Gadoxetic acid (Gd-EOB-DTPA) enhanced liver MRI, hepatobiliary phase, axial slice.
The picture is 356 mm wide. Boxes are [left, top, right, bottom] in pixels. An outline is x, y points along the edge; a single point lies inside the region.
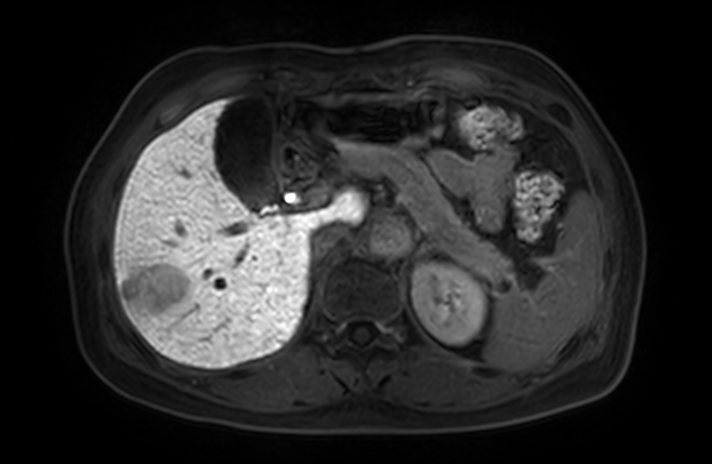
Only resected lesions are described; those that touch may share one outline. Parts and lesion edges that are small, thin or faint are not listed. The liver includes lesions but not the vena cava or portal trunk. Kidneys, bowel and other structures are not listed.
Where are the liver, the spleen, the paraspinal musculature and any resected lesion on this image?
The liver occupies outline 216,102 221,102 221,109 213,130 215,167 225,187 248,212 260,218 317,214 344,192 355,192 365,207 359,221 318,221 309,230 301,315 291,335 277,349 225,367 202,367 164,355 134,325 120,293 114,238 120,202 142,152 190,114. The spleen lies at outline 578,196 591,202 597,224 595,287 591,288 583,317 559,347 544,353 535,363 490,363 488,338 496,306 512,296 531,294 554,271 556,240 560,239 568,208. Right paraspinal musculature: outline 304,350 321,350 323,359 332,362 353,362 355,387 326,369 343,388 341,397 327,403 258,405 230,401 208,385 214,378 277,372 293,364. The left paraspinal musculature lies at (418, 380). The liver lesion lies at outline 158,264 169,264 183,272 189,278 189,289 175,305 163,311 138,313 124,299 122,282 134,272, 35 mm across on this slice, hypointense relative to the liver.